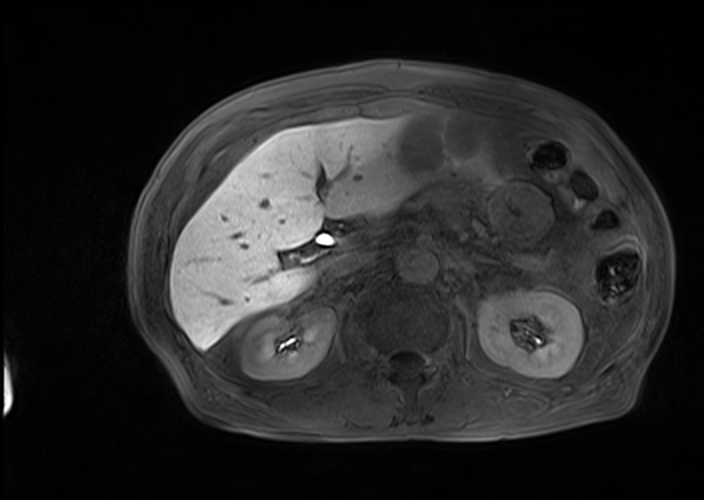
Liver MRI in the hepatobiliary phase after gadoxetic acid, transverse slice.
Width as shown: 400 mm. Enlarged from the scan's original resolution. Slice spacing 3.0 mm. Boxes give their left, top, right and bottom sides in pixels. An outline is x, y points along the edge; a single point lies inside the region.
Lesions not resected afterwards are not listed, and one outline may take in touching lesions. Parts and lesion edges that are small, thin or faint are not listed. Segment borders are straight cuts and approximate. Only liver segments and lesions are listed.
Couinaud segment III lies at outline (412, 112) (465, 112) (477, 118) (485, 130) (495, 167) (505, 182) (503, 187) (434, 183) (402, 201) (393, 211) (334, 217) (328, 209) (332, 180) (326, 173) (320, 124) (352, 116) (401, 118). Couinaud segment IV occupies outline (314, 124) (319, 124) (325, 154) (325, 167) (317, 174) (315, 193) (329, 210) (317, 233) (238, 169) (244, 158) (276, 134). Couinaud segment V occupies outline (236, 168) (315, 235) (295, 247) (280, 249) (275, 254) (275, 267) (170, 267) (184, 228). Couinaud segment VI occupies outline (170, 268) (323, 269) (295, 297) (246, 313) (217, 341) (196, 347) (186, 337) (172, 309). The hepatic lesion is seen at outline (450, 112) (465, 112) (481, 122) (485, 145) (479, 161) (454, 163) (450, 159) (425, 179) (404, 177) (396, 163) (396, 138) (400, 126) (418, 114) (441, 116), in Couinaud segment III, measuring 54 mm on this slice, hypointense to the surrounding liver.